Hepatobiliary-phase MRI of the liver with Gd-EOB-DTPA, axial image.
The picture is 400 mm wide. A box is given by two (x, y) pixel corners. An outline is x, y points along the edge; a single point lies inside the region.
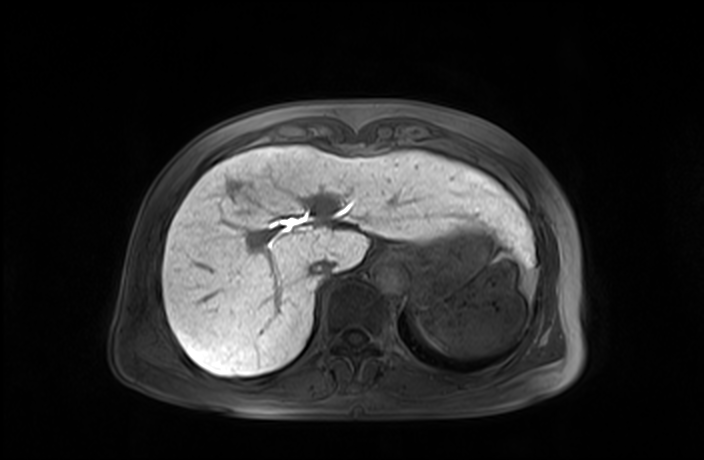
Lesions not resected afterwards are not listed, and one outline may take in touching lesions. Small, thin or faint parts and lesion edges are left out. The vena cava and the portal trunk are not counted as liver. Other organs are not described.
The liver occupies outline (276, 144) (334, 156) (421, 150) (467, 164) (517, 204) (535, 263) (526, 267) (511, 241) (481, 225) (394, 239) (362, 229) (339, 195) (310, 195) (299, 215) (277, 219) (308, 232) (359, 232) (361, 261) (335, 273) (329, 259) (309, 266) (313, 317) (293, 359) (253, 375) (210, 373) (168, 319) (170, 224) (206, 172). The spleen is seen at (424, 264)-(523, 353).